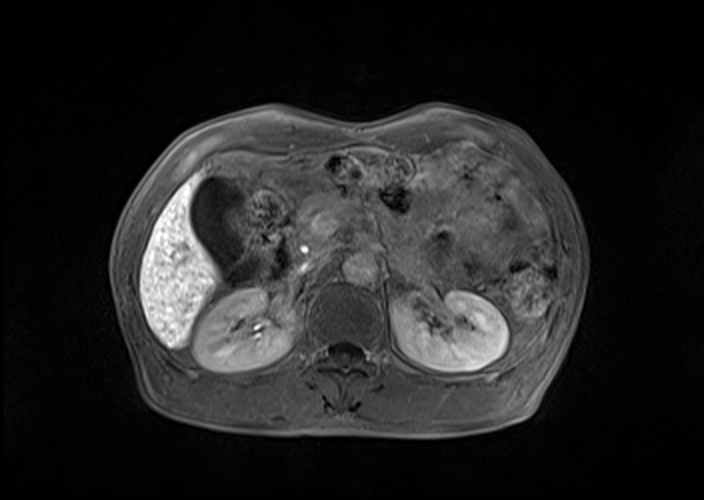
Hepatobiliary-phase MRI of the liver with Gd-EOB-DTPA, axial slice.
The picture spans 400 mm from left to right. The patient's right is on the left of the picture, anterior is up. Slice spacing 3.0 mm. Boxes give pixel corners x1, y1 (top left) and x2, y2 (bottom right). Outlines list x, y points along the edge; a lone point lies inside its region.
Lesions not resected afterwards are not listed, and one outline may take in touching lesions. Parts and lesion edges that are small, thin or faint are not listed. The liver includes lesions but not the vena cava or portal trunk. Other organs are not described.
The liver lies at x1=140 y1=168 x2=217 y2=347. The right paraspinal musculature is seen at (286, 396). The left paraspinal musculature is seen at (395, 399).
No resected lesion lies on this slice.